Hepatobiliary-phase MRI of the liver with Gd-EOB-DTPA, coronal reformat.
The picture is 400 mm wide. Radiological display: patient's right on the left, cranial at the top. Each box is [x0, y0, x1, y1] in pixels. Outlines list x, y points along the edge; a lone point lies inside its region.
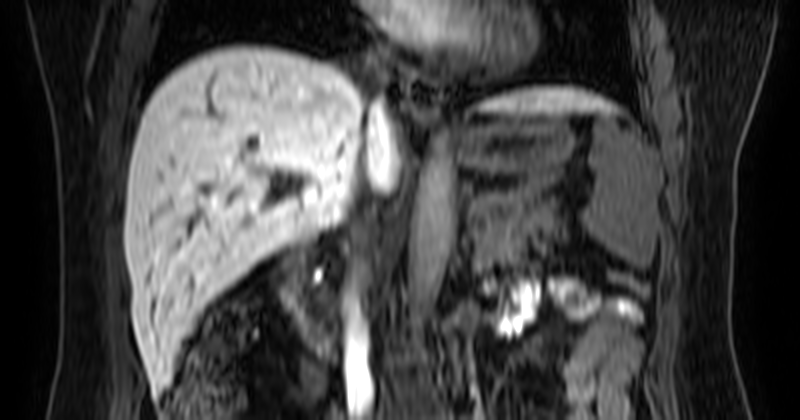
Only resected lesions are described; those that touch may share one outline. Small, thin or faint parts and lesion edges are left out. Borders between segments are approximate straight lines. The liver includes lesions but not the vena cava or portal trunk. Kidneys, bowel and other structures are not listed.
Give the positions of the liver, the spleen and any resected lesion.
The liver lies at outline 229,44 280,48 338,72 359,101 359,132 364,130 372,97 382,96 395,129 391,134 397,174 390,191 377,191 359,167 351,194 339,201 326,223 283,243 209,299 173,353 169,382 153,391 132,322 132,281 124,250 132,153 142,117 160,85 189,60 and box [484, 84, 623, 115]. The spleen is seen at [580, 112, 655, 267].
This slice passes through no resected lesion.